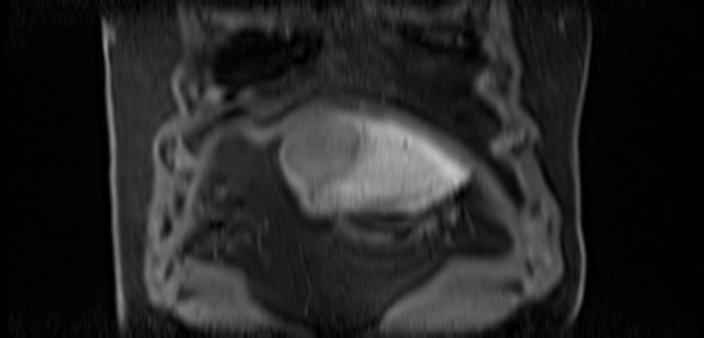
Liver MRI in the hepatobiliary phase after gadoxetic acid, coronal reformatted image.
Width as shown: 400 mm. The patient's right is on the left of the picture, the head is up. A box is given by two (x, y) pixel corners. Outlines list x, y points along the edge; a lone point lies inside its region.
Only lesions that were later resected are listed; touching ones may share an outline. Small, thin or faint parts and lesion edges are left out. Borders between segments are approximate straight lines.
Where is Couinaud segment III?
(280, 116)-(469, 216).
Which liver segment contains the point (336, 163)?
Couinaud segment III.
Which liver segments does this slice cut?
Couinaud segment III.
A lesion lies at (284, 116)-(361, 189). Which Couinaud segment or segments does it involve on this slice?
Couinaud segment III.